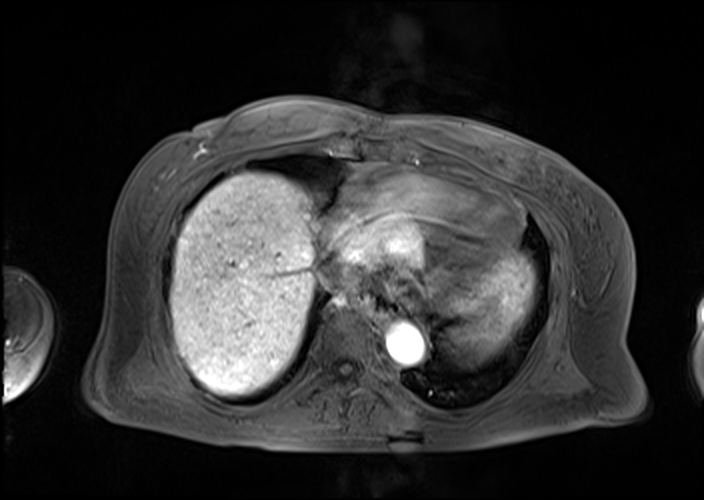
Liver MRI in the hepatobiliary phase after gadoxetic acid, transverse slice.
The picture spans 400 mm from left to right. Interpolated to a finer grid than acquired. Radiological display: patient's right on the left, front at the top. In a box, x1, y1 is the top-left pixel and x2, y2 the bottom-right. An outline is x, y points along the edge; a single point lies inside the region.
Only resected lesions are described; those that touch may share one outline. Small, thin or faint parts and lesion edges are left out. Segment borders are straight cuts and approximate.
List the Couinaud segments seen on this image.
Segments II, IV, VII and VIII.
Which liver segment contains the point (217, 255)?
Segment VIII (right anterior section, superior).
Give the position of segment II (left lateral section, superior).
Outline 518,256 533,270 535,285 517,327 501,341 494,341 490,320 472,317 468,313 468,302 504,260.
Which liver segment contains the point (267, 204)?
Segment IV (left medial section).